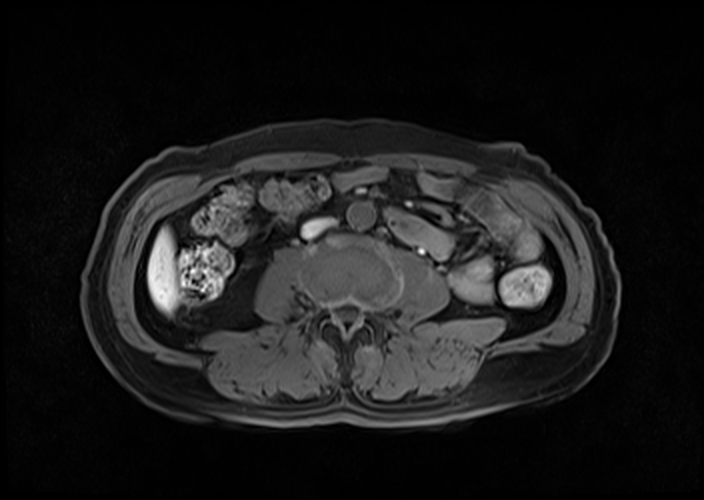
Hepatobiliary-phase MRI of the liver with Gd-EOB-DTPA, transverse slice.
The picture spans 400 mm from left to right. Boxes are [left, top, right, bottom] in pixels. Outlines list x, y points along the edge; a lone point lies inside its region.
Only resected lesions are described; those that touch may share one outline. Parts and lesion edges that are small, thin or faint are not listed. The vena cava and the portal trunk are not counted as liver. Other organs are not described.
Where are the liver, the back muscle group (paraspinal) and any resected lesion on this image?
The liver lies at [148, 226, 177, 313]. The right back muscle group (paraspinal) occupies [206, 330, 333, 401]. Left back muscle group (paraspinal): [354, 340, 475, 401].